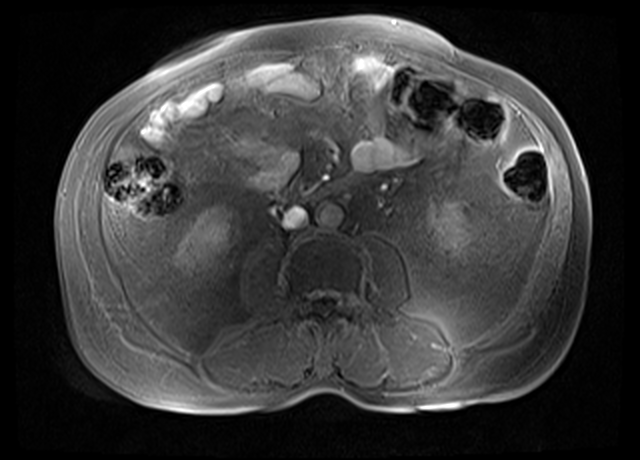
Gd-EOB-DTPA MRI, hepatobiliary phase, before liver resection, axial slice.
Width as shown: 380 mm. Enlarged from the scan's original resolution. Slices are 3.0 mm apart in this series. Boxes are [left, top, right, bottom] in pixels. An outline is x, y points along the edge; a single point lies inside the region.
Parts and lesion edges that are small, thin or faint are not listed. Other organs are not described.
The right paraspinal musculature is seen at outline 272,330 279,330 282,334 288,330 307,330 311,336 307,365 297,381 282,385 268,379 267,393 220,391 206,381 202,373 204,358 235,348 252,336 269,334. The left paraspinal musculature is seen at outline 354,322 360,332 368,322 387,324 435,346 445,356 443,373 399,389 384,389 381,381 377,387 364,387 346,379 336,363 334,338 351,330.